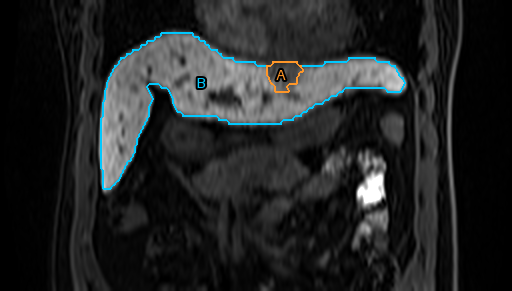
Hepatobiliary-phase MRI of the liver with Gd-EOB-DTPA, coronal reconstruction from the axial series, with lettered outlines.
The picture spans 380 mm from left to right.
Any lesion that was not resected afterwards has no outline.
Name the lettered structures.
A: liver lesion (later resected)
B: liver